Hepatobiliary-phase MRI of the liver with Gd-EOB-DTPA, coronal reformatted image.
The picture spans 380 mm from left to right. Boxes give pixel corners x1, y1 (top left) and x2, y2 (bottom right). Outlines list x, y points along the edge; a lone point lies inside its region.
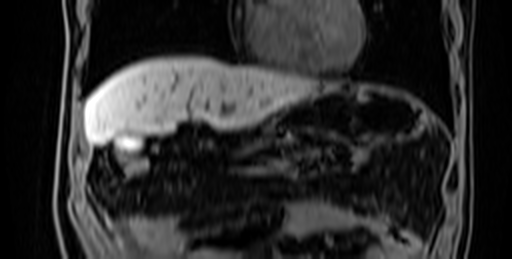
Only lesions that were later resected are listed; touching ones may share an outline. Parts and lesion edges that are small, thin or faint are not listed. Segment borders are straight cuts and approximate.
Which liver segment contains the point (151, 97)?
Segment IV.
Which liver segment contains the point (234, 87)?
Segment II.
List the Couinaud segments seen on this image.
Segments II, III, IV and V.